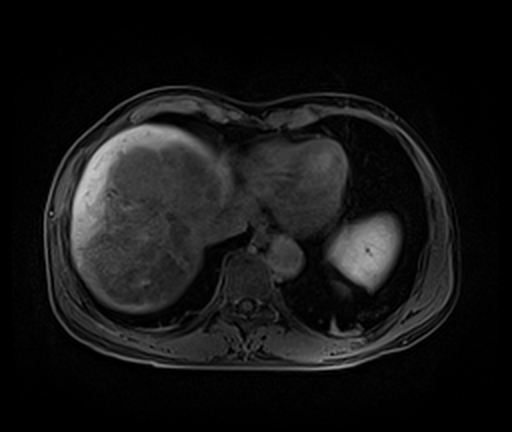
Liver MRI in the hepatobiliary phase after gadoxetic acid, transverse slice.
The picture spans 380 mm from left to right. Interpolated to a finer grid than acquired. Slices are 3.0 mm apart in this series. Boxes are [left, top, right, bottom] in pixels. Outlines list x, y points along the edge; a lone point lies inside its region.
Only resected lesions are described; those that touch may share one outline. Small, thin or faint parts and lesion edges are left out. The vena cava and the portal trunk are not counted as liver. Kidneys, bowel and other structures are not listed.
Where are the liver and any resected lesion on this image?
Liver: [70, 126, 225, 311] and [330, 214, 397, 283]. Liver lesion: [82, 144, 221, 309], 132 mm across on this slice, hypointense relative to the liver.